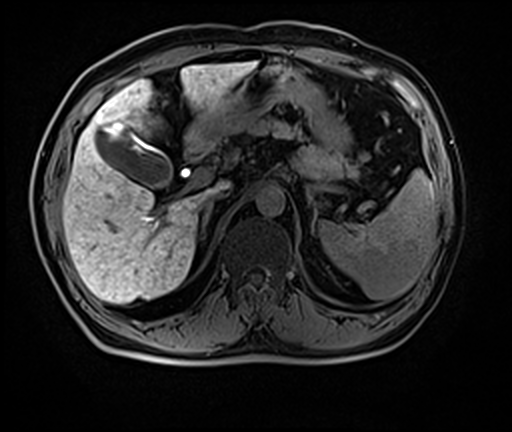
Gadoxetic acid (Gd-EOB-DTPA) enhanced liver MRI, hepatobiliary phase, axial slice.
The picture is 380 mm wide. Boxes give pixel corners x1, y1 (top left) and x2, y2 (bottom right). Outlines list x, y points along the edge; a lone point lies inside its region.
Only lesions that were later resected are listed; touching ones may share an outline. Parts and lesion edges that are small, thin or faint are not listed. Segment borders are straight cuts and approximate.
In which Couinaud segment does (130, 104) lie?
Segment IV.
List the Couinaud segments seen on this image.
Segments III, IV, V and VI.
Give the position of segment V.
Outline 84,130 93,134 95,149 110,168 151,192 153,205 149,215 154,220 163,220 172,204 186,198 197,198 195,217 147,227 112,229 81,237 66,237 64,194 70,181 76,146.